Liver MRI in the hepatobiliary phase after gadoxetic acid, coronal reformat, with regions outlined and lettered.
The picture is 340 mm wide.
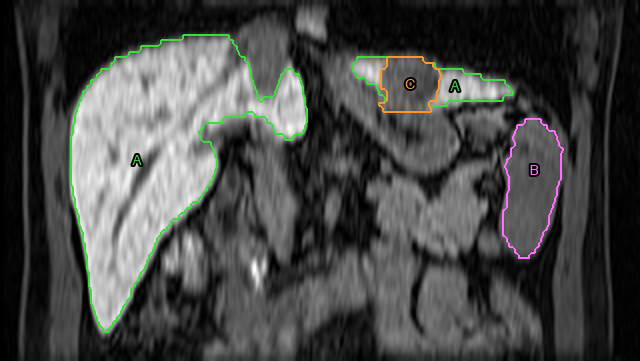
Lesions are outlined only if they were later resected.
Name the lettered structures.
A: liver
B: spleen
C: focal liver lesion (later resected)